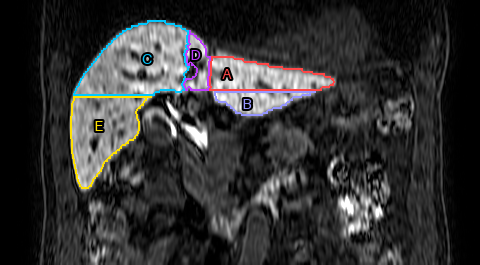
Gadoxetic acid (Gd-EOB-DTPA) enhanced liver MRI, hepatobiliary phase, coronal reconstruction from the axial series, with regions outlined and lettered.
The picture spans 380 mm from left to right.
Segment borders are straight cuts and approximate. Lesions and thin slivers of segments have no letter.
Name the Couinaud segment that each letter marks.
A: segment II (left lateral section, superior)
B: segment III (left lateral section, inferior)
C: segment VIII (right anterior section, superior)
D: segment IV (left medial section)
E: segment V (right anterior section, inferior)